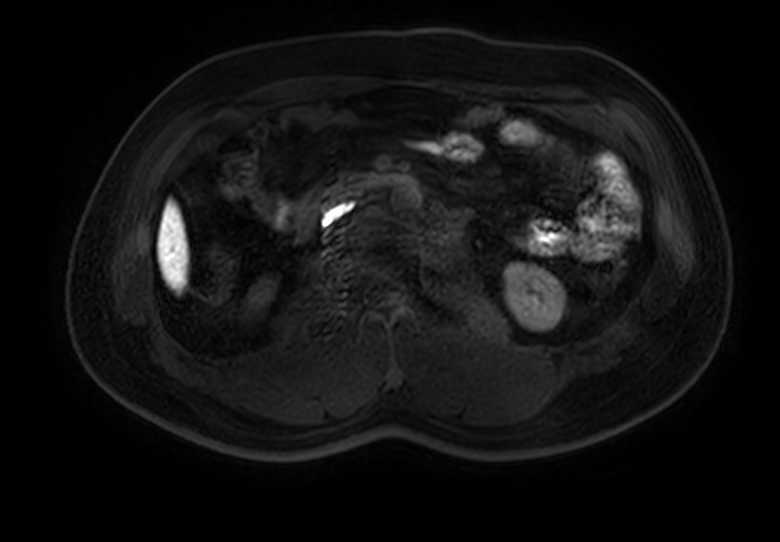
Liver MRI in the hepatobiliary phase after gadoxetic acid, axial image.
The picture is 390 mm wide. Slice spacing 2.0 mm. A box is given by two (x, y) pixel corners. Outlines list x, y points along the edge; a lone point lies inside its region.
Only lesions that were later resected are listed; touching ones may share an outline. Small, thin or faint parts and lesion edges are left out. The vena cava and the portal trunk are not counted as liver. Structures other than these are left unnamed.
The liver occupies outline (170, 194) (177, 200) (183, 216) (191, 262) (189, 281) (185, 293) (181, 295) (170, 293) (160, 275) (160, 264) (158, 263) (160, 261) (158, 253) (160, 210) (166, 196). The right paraspinal muscle group (erector spinae) occupies outline (368, 328) (377, 328) (387, 336) (389, 363) (383, 383) (375, 388) (375, 395) (361, 411) (315, 423) (292, 423) (240, 403) (232, 391) (232, 380) (240, 374) (257, 372) (303, 354) (308, 348). The left paraspinal muscle group (erector spinae) is seen at outline (440, 326) (455, 326) (492, 348) (549, 362) (555, 377) (547, 401) (525, 421) (507, 425) (474, 425) (471, 421) (428, 413) (410, 387) (406, 338) (421, 338).
No resected lesion lies on this slice.